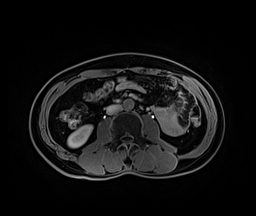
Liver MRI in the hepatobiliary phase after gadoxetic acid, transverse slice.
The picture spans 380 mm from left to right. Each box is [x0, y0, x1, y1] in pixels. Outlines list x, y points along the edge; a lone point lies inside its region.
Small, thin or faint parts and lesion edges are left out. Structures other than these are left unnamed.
The right back muscle group (paraspinal) is seen at outline 102,148 108,148 111,150 118,151 123,150 125,152 125,157 119,170 107,171 104,169 103,173 95,173 80,165 78,161 78,157 81,154 95,154. The left back muscle group (paraspinal) occupies outline 152,145 157,145 160,147 162,151 175,156 175,167 165,172 137,169 133,162 134,156 142,150 147,150.